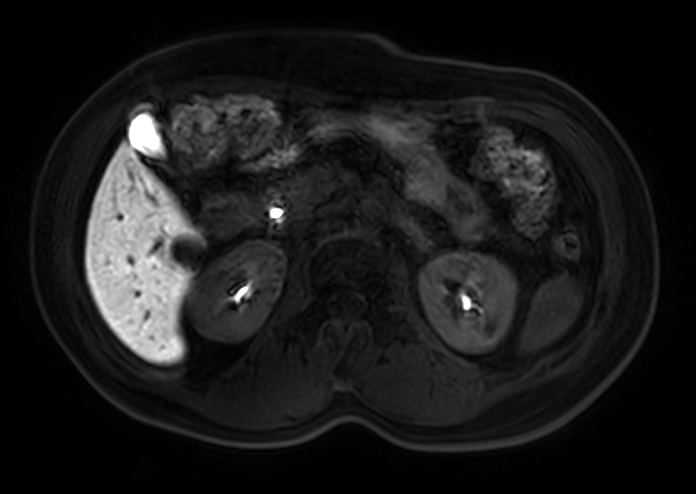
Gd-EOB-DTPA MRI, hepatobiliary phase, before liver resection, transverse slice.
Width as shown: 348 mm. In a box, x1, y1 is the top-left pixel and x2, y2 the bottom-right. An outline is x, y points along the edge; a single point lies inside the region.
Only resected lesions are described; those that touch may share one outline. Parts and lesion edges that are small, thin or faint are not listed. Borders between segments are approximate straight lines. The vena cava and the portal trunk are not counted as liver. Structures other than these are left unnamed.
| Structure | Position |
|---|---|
| liver | x1=86 y1=142 x2=201 y2=363 |
| spleen | x1=518 y1=284 x2=577 y2=349 |
| right paraspinal muscle group (erector spinae) | x1=204 y1=336 x2=333 y2=427 |
| left paraspinal muscle group (erector spinae) | x1=350 y1=338 x2=485 y2=419 |
No resected lesion lies on this slice.